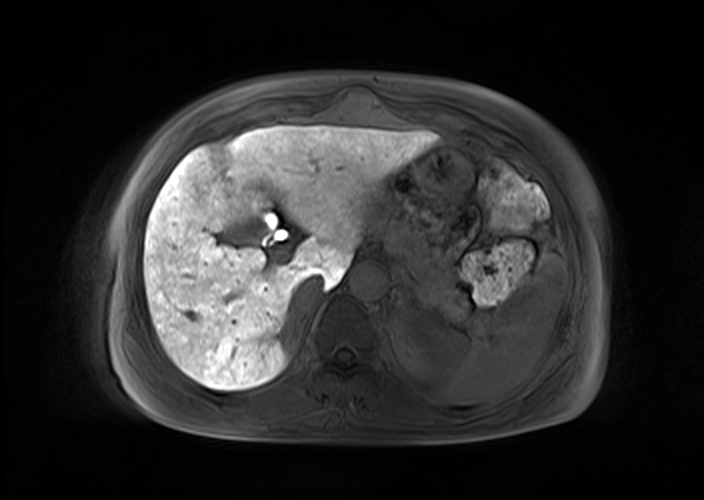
Gadoxetic acid (Gd-EOB-DTPA) enhanced liver MRI, hepatobiliary phase, axial slice.
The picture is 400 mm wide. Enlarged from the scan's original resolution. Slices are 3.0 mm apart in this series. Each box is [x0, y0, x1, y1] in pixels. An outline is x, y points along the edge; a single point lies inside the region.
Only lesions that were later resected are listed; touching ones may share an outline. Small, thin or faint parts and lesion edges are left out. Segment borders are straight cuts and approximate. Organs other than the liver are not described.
Located structures:
- Segment I: (318, 258)
- Segment III: (319, 175)
- Segment IV: (203, 175)
- Segment V: (185, 270)
- Segment VI: (227, 349)
This slice passes through no resected lesion.